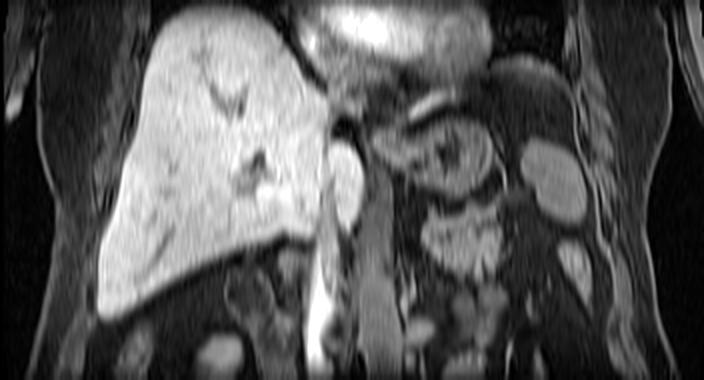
Liver MRI in the hepatobiliary phase after gadoxetic acid, coronal reformatted image.
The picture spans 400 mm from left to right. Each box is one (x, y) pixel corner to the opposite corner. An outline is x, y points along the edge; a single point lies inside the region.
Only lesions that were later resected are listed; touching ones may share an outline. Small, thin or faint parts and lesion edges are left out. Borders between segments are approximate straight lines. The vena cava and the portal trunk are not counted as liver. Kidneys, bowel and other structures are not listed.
The liver occupies box (96, 5) to (363, 321) and point (421, 106). Spleen: (522, 143) to (583, 221).
No resected lesion lies on this slice.